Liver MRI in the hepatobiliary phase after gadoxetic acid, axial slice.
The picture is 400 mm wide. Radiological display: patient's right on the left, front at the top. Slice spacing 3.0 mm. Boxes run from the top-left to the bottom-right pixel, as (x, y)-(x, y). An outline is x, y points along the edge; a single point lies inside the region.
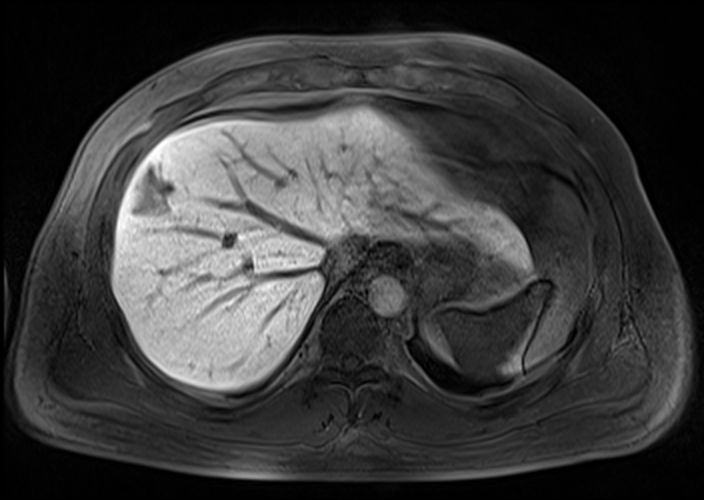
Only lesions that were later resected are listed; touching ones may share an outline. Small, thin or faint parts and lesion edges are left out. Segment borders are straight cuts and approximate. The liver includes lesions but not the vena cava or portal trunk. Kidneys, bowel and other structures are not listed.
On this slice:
- Liver: outline (356, 106) (385, 114) (440, 178) (462, 196) (507, 216) (525, 240) (533, 273) (512, 269) (461, 235) (408, 239) (350, 233) (323, 246) (321, 261) (311, 266) (323, 276) (323, 289) (293, 345) (261, 379) (235, 391) (218, 391) (154, 365) (136, 343) (112, 287) (114, 224) (138, 162) (170, 136) (194, 126) (313, 120)
- Spleen: outline (528, 296) (539, 296) (535, 315) (515, 353) (506, 355) (495, 365) (472, 367) (464, 363) (440, 331) (440, 318) (446, 314) (485, 314) (486, 310) (517, 304) (518, 300)
- Lesion: outline (148, 162) (155, 162) (163, 170) (163, 175) (173, 180) (175, 191) (169, 198) (171, 207) (167, 213) (155, 217) (138, 217) (130, 209) (132, 184); in segment 8; measuring 33 mm on this slice; darker than the surrounding parenchyma